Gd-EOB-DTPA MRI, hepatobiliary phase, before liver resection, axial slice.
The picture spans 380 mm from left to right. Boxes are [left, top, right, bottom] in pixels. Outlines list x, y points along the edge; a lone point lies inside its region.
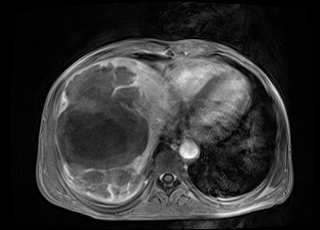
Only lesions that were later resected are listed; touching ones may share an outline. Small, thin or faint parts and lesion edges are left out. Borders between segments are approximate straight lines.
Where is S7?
Outline 55,113 160,118 170,120 165,123 159,132 157,140 151,150 148,169 139,189 128,199 112,202 91,199 84,194 74,190 65,180 57,157 55,141 53,137 53,121.
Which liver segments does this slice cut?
S7 and S8.
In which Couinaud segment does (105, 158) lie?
S7.
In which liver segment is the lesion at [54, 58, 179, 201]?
S7 and S8.
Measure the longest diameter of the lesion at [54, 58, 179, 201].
About 173 mm.
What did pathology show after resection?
Hepatic metastasis.